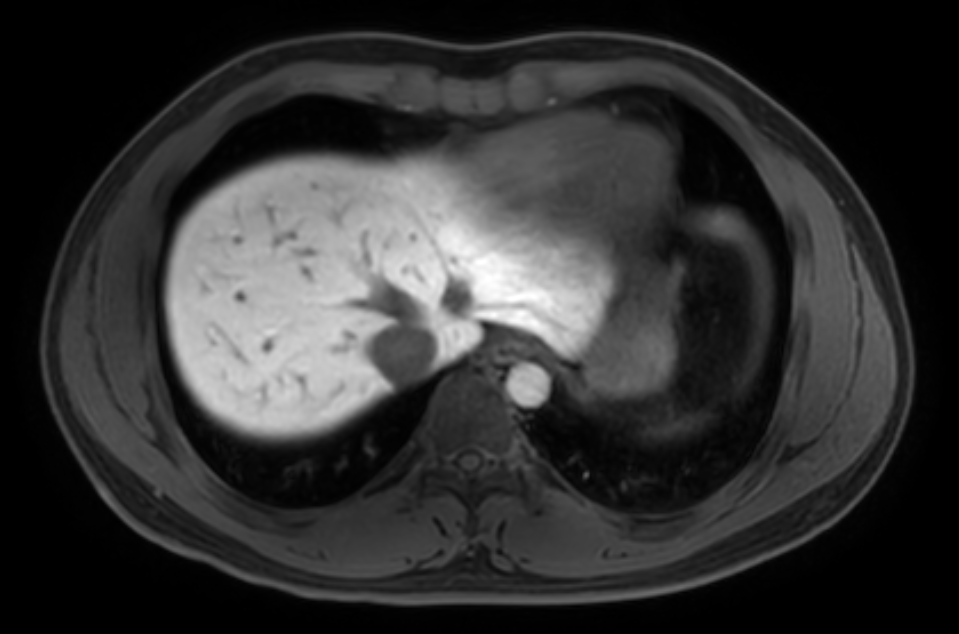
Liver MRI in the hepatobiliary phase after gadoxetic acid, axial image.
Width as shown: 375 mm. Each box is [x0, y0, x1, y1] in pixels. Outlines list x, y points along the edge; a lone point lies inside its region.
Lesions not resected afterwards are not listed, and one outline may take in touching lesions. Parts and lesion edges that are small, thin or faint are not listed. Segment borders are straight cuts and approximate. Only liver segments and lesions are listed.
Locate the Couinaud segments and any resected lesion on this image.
Segment I: outline 443,310 470,317 479,322 481,328 479,341 465,353 447,362 439,359 436,340 427,325 429,317. Segment II occupies outline 402,162 449,168 500,226 524,230 544,242 575,244 607,267 609,293 600,321 577,353 564,355 524,327 475,321 451,307 431,316 423,314 391,170 391,164. Segment IV lies at outline 304,157 390,164 419,307 394,295 381,295 237,179 256,168. Segment VII is seen at outline 352,351 367,351 385,379 385,389 342,419 303,433 260,433 237,426 201,401 183,371 183,363. Segment VIII: outline 233,180 385,296 390,323 367,350 180,362 167,302 173,246 196,205.